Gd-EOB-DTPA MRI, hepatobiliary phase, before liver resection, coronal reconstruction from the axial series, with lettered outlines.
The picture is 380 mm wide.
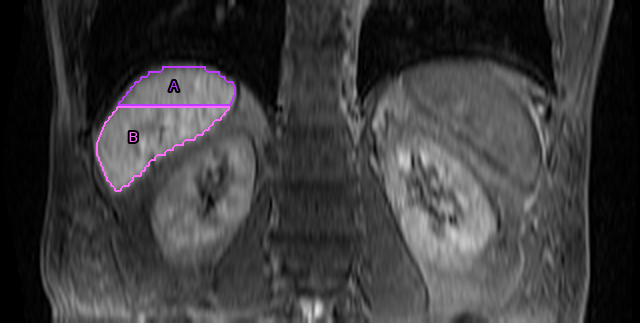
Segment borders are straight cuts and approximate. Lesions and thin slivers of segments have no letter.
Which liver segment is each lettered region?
A: segment 7
B: segment 6